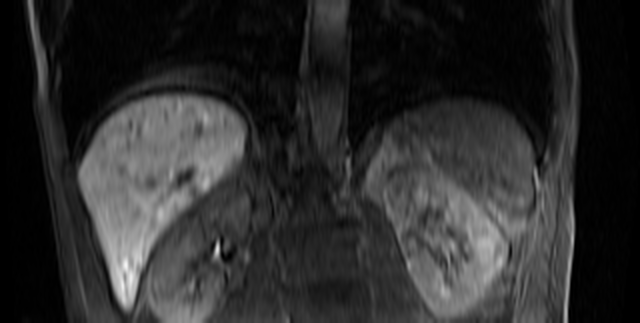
Hepatobiliary-phase MRI of the liver with Gd-EOB-DTPA, coronal reconstruction from the axial series.
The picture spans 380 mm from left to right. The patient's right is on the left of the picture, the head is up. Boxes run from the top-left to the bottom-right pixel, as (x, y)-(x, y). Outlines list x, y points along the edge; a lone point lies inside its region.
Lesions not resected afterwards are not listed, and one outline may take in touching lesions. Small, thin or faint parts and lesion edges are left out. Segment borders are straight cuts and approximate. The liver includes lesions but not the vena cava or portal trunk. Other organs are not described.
Liver: outline (145, 96) (204, 96) (207, 101) (220, 101) (241, 122) (243, 145) (237, 165) (228, 166) (216, 176) (204, 196) (183, 196) (181, 210) (169, 213) (169, 225) (161, 226) (149, 243) (137, 273) (131, 306) (123, 307) (80, 185) (80, 167) (104, 122) (115, 111). Spleen: (424, 101)-(533, 211).
No lesion that was later resected is cut by this slice.